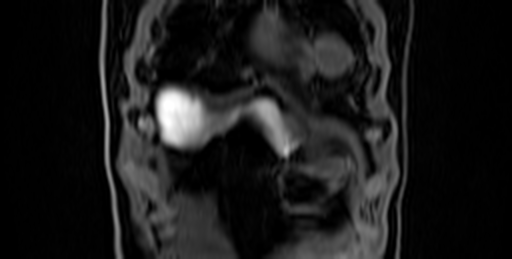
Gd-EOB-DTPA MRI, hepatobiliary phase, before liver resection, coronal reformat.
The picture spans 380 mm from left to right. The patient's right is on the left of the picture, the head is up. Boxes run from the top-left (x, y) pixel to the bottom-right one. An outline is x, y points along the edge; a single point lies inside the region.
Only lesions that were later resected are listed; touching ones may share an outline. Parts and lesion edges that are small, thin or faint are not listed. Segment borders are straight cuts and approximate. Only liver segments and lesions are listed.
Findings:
- Couinaud segment III: outline 260,109 278,109 287,124 303,134 303,144 296,145 288,157 277,157 272,152 266,122 262,120
- Couinaud segment IV: outline 169,85 177,89 196,89 207,98 203,128 197,130 197,136 206,138 210,130 215,130 210,141 202,141 200,145 162,144 164,118 160,112 160,94
No lesion that was later resected is cut by this slice.